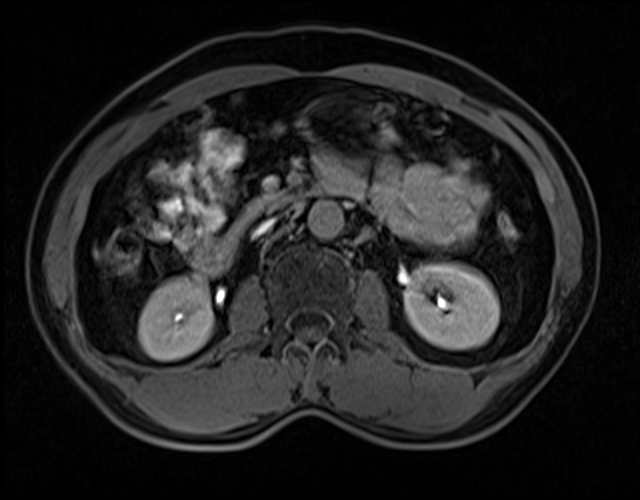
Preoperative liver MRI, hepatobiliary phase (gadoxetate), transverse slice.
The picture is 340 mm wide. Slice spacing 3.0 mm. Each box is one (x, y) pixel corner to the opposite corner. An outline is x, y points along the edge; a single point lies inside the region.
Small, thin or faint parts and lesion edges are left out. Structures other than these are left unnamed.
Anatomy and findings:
- Right paraspinal muscle group (erector spinae): (140, 356) to (309, 431)
- Left paraspinal muscle group (erector spinae): (322, 352) to (475, 429)